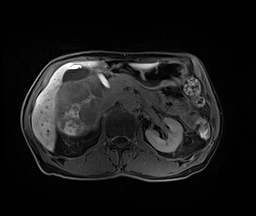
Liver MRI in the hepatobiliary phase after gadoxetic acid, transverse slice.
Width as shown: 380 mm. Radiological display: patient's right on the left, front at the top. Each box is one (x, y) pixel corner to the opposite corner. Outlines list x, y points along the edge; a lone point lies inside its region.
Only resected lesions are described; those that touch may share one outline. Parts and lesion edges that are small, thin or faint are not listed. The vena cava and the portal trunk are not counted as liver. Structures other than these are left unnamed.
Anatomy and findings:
- Liver: outline 84,60 100,60 91,66 76,65 71,67 62,76 62,80 68,82 79,80 88,75 97,76 103,86 105,97 102,112 93,127 83,134 64,134 56,124 54,146 50,150 35,137 32,129 33,110 40,92 59,67 and outline 156,62 158,62 157,65 152,65 146,67 144,69 136,69 128,64 128,63 155,63
- Right paraspinal musculature: outline 101,147 111,151 112,153 115,153 117,160 115,163 111,163 113,169 100,173 81,173 65,166 66,162 78,159 84,158 85,163 88,155
- Left paraspinal musculature: outline 134,149 138,152 148,153 154,156 157,162 174,162 178,164 178,166 176,169 160,175 126,170 125,167 127,164 123,164 123,157 126,153 125,151 130,150 132,152
- Liver lesion: outline 93,75 98,78 100,83 103,86 103,104 100,114 96,121 96,123 88,132 77,135 67,135 60,131 56,124 56,95 58,89 64,82 83,80; longest diameter 99 mm here; darker than the surrounding parenchyma